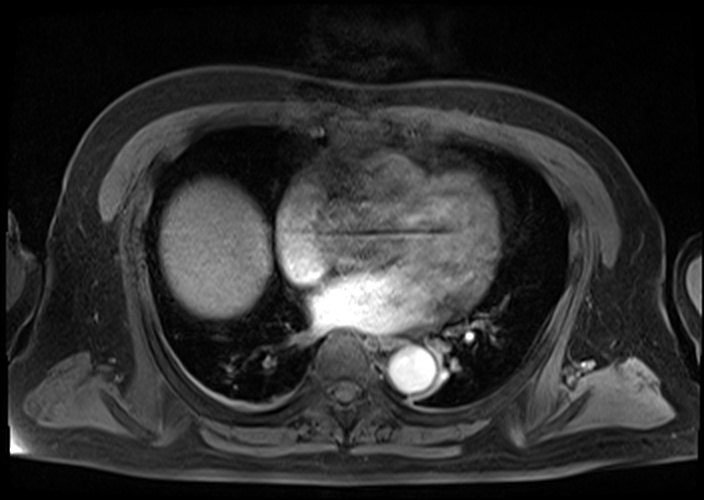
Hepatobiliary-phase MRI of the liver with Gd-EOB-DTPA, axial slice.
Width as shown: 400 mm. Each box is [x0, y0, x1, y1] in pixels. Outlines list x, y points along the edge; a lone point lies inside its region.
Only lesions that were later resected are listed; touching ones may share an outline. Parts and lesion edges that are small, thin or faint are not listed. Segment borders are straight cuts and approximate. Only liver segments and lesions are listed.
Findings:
- Segment IV: outline 200,184 225,184 239,190 251,202 263,225 192,189
- Segment VII: outline 238,306 249,307 229,317 208,317 198,313 202,310
- Segment VIII: outline 190,188 265,228 271,267 251,305 194,311 170,283 164,269 162,222 168,208
No lesion that was later resected is cut by this slice.